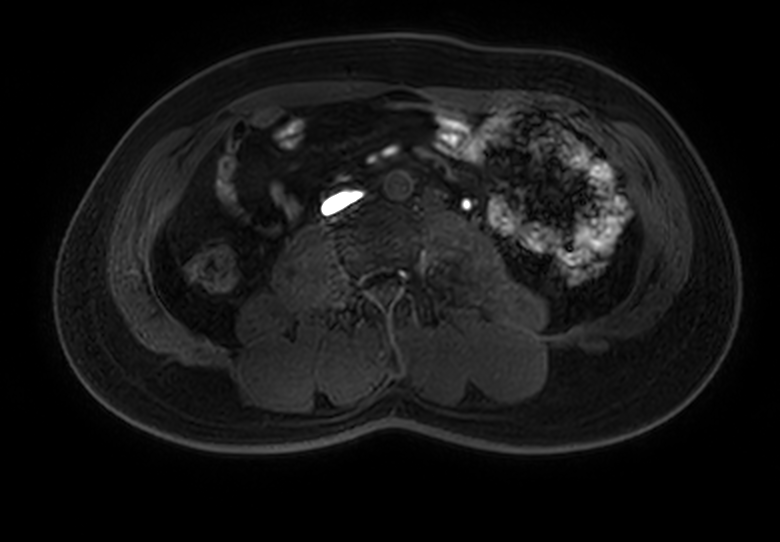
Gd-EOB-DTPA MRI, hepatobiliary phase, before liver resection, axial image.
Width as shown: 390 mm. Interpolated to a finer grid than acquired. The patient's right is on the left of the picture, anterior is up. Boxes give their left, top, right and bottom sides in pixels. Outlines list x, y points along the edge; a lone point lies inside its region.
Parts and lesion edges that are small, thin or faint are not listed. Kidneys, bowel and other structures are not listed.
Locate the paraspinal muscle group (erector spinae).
Right paraspinal muscle group (erector spinae): outline (278, 326) (283, 328) (284, 338) (295, 338) (300, 326) (375, 330) (383, 379) (351, 405) (338, 405) (321, 393) (315, 396) (311, 411) (276, 411) (260, 405) (244, 389) (238, 366) (246, 346). The left paraspinal muscle group (erector spinae) is seen at outline (456, 308) (483, 312) (483, 319) (494, 324) (515, 322) (541, 338) (547, 358) (543, 385) (517, 403) (498, 401) (471, 381) (465, 382) (465, 397) (459, 403) (426, 399) (412, 377) (400, 332) (408, 324) (435, 326).